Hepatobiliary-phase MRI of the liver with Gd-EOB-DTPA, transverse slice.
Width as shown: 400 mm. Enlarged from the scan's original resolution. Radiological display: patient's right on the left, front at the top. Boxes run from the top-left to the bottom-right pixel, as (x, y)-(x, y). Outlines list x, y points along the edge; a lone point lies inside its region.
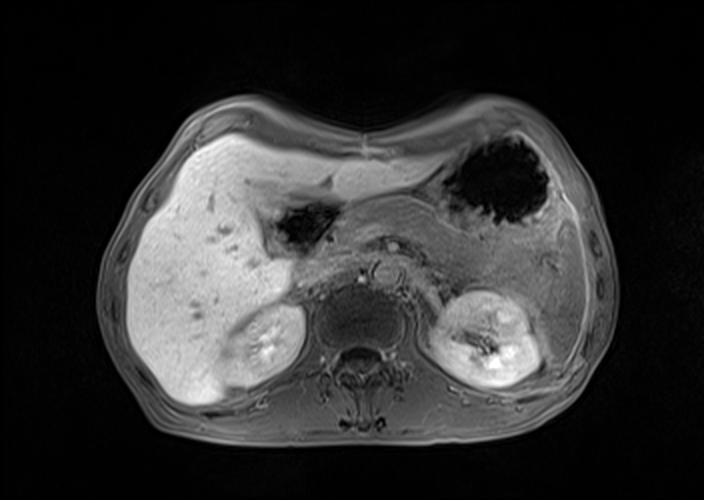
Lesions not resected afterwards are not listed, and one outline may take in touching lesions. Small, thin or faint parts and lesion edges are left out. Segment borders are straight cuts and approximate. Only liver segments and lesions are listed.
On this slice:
- S3: (348, 180)
- S4: (271, 177)
- S5: (203, 248)
- S6: (182, 350)
No lesion that was later resected is cut by this slice.